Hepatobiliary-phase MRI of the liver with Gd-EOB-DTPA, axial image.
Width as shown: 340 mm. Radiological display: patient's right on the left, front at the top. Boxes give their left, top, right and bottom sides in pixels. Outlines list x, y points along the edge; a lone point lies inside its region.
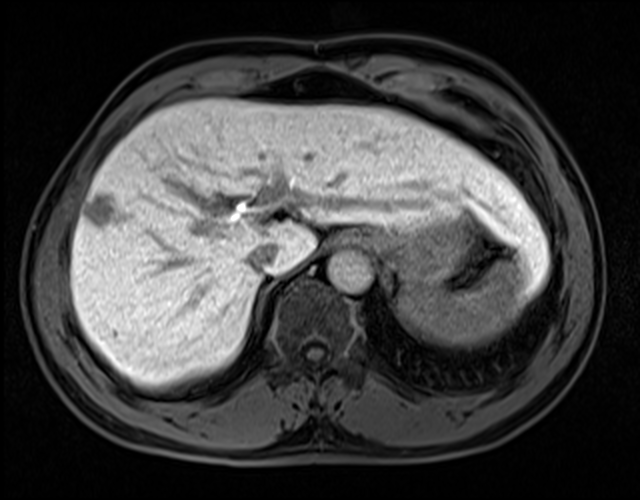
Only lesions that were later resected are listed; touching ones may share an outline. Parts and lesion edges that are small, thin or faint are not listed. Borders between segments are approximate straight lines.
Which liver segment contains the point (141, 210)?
Segment 8.
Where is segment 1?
Outline (286, 218) (307, 224) (315, 236) (315, 247) (291, 269) (283, 273) (270, 273) (266, 268) (272, 265) (276, 248) (269, 243) (258, 243) (258, 236) (272, 222).
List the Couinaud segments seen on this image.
Segments 1, 2, 4, 7 and 8.
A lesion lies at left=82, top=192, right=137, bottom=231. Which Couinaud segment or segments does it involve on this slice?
Segment 8.
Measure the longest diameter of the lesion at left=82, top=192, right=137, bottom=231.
About 31 mm.
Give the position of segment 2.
Outline (288, 106) (391, 110) (469, 148) (505, 176) (535, 218) (547, 252) (543, 275) (534, 277) (522, 250) (502, 239) (471, 207) (464, 207) (453, 217) (407, 229) (373, 221) (306, 221) (286, 177).
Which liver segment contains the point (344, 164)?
Segment 2.
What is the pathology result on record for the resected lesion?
Hepatocellular carcinoma with intrahepatic cholangiocarcinoma.